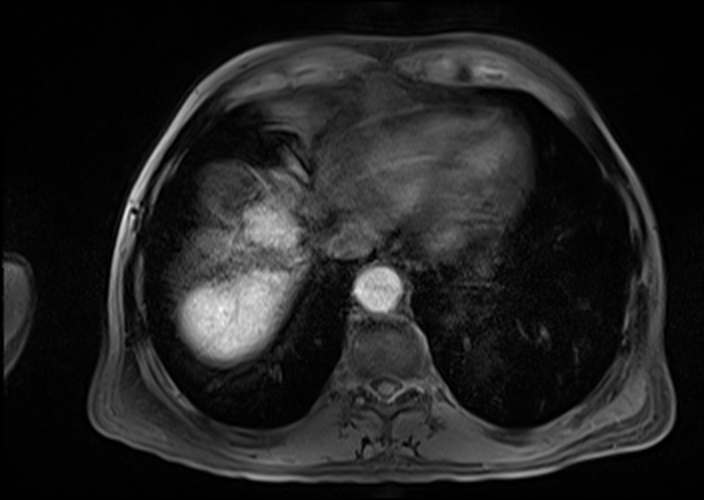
Liver MRI in the hepatobiliary phase after gadoxetic acid, transverse slice.
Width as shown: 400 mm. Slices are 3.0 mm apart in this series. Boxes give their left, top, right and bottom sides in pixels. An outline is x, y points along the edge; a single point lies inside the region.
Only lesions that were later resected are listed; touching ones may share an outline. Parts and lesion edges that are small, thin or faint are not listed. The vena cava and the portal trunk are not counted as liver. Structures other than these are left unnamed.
Findings:
- Liver: left=182, top=198, right=295, bottom=359
No lesion that was later resected is cut by this slice.